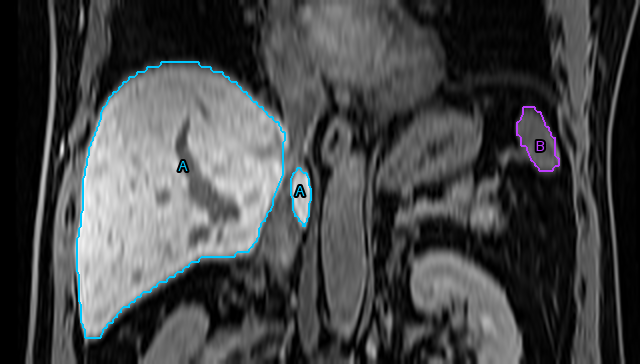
Gd-EOB-DTPA MRI, hepatobiliary phase, before liver resection, coronal reformatted image, with lettered outlines.
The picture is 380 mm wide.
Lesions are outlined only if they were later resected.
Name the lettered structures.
A: liver
B: spleen